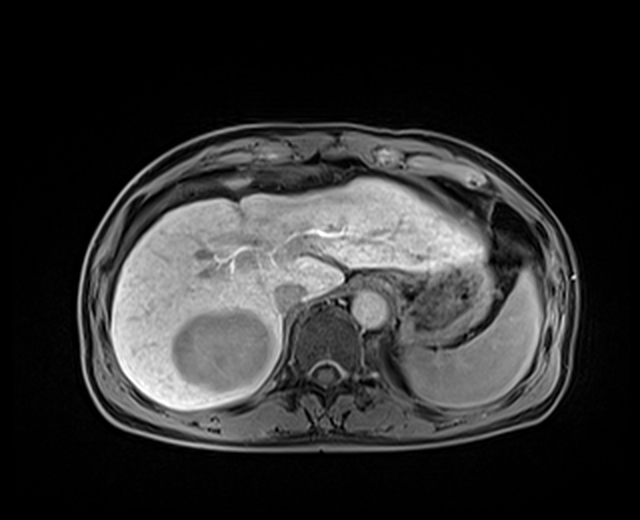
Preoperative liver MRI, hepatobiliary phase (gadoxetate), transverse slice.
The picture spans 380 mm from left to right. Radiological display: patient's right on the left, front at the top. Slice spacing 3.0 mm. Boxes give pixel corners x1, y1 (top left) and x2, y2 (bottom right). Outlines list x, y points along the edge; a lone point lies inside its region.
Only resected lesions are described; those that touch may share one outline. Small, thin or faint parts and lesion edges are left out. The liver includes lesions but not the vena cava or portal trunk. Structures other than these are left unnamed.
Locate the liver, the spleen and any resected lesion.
The liver lies at outline 356,178 385,178 433,202 473,230 487,253 437,271 350,269 320,255 343,274 343,283 309,301 302,299 306,290 301,283 282,283 271,292 281,316 281,351 255,391 223,405 178,411 146,397 132,383 110,339 114,286 132,246 162,212 212,198 289,198 339,188. Spleen: outline 524,274 531,276 535,288 537,337 511,387 479,403 438,403 414,389 404,371 404,352 414,346 428,352 453,352 485,336 498,323 502,308. Hepatic lesion: outline 230,308 251,312 267,326 273,338 275,357 265,379 241,393 208,393 186,385 178,377 170,357 174,334 192,318, 63 mm across on this slice, darker than the surrounding parenchyma.